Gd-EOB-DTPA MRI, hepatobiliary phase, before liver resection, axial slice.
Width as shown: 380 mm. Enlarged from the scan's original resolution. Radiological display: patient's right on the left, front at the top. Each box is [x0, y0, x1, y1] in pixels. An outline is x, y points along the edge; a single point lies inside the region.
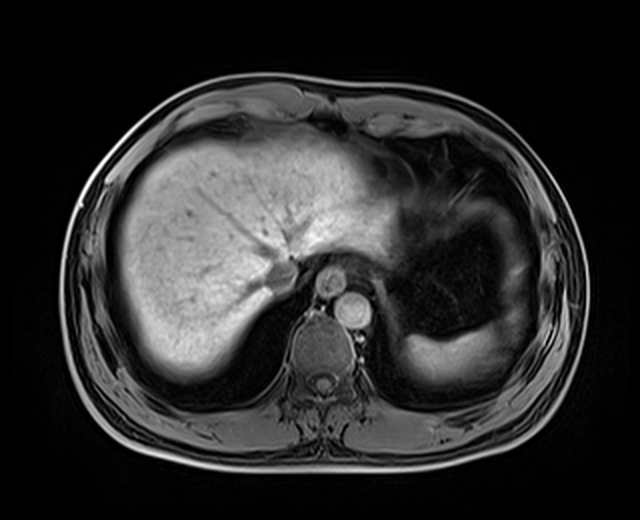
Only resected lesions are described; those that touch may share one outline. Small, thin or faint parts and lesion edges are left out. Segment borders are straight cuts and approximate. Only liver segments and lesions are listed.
Anatomy and findings:
- Segment II: outline 300,142 329,144 349,156 363,174 369,193 391,204 393,215 389,239 381,253 368,253 343,245 316,249 305,255 290,253 276,146
- Segment IV: outline 202,142 232,148 275,146 289,255 272,257 150,171 172,152
- Segment VII: outline 256,284 269,290 267,301 247,320 229,351 213,367 187,375 176,373 160,365 146,351 136,318
- Segment VIII: outline 148,172 269,254 271,265 259,283 134,317 122,277 120,244 128,208
No resected lesion lies on this slice.